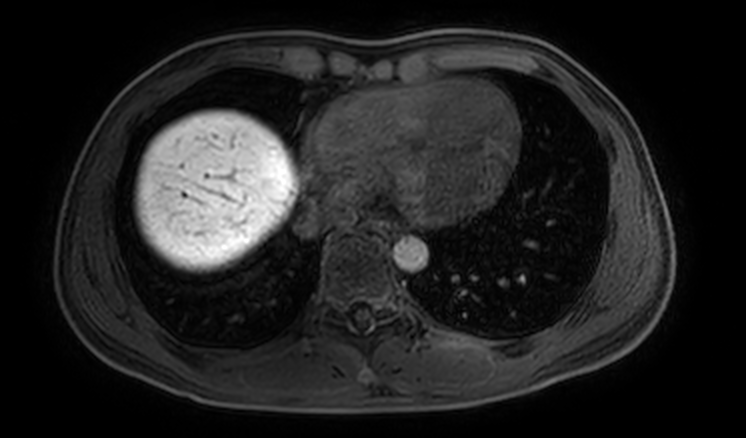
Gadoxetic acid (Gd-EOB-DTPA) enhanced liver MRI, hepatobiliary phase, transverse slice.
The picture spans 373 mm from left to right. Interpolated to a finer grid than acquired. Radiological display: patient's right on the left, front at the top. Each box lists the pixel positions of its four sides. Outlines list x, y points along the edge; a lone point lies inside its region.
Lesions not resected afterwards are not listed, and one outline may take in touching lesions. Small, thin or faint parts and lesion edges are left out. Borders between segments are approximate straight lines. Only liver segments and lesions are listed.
Segment IV: outline (210, 110) (239, 110) (269, 128) (289, 154) (297, 197) (174, 123) (182, 116). Segment VII is seen at outline (248, 252) (251, 255) (245, 261) (231, 267) (203, 273) (190, 273) (182, 269) (182, 266). Segment VIII occupies outline (172, 122) (297, 198) (297, 209) (291, 219) (255, 251) (247, 253) (181, 267) (170, 267) (150, 253) (134, 223) (132, 180) (146, 144) (160, 128).